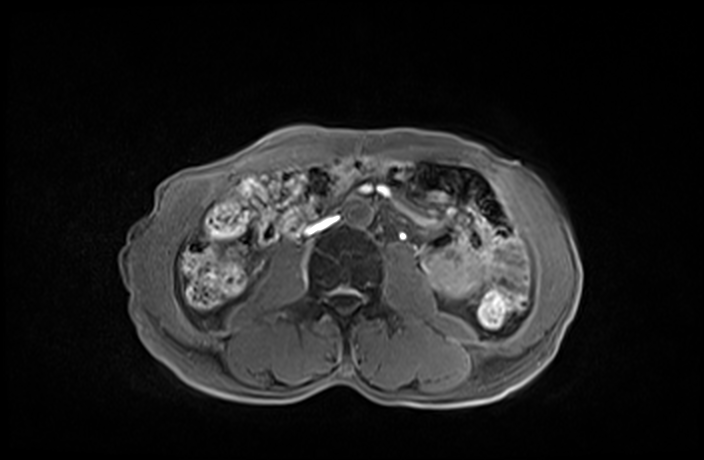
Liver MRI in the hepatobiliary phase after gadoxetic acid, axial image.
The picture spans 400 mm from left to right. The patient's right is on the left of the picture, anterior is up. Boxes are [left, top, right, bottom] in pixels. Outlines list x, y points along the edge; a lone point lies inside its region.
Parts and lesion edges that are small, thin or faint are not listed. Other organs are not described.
{"right paraspinal muscle group (erector spinae)": "[230, 324, 331, 381]", "left paraspinal muscle group (erector spinae)": "[358, 328, 465, 385]"}